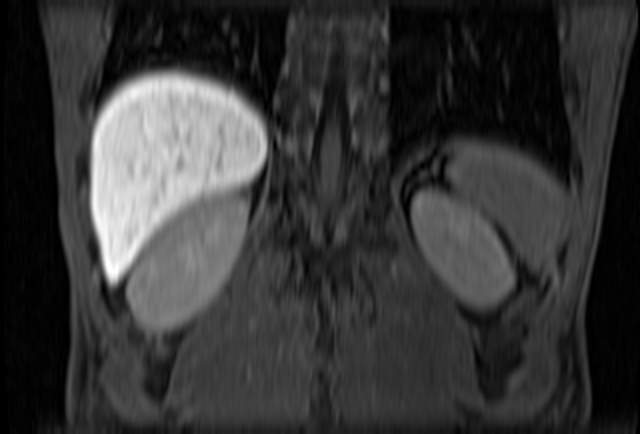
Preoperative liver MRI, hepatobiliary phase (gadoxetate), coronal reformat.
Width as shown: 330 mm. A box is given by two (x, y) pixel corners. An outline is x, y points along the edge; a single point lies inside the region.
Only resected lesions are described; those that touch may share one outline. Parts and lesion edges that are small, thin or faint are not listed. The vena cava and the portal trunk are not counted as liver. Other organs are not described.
Located structures:
- Liver: outline (167, 68) (182, 68) (185, 75) (210, 75) (213, 81) (228, 81) (231, 88) (238, 88) (261, 116) (269, 154) (263, 157) (254, 182) (239, 182) (236, 189) (201, 189) (194, 202) (185, 202) (176, 216) (167, 216) (111, 291) (90, 215) (90, 137) (96, 116) (123, 81) (131, 75) (164, 75)
- Spleen: outline (463, 142) (502, 142) (511, 156) (528, 156) (539, 174) (549, 177) (549, 188) (557, 191) (563, 208) (557, 218) (559, 235) (544, 263) (525, 263) (514, 238) (490, 215) (485, 203) (458, 195) (458, 184) (450, 177)
No resected lesion lies on this slice.